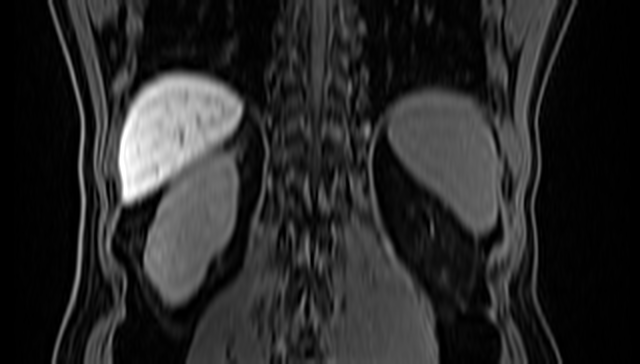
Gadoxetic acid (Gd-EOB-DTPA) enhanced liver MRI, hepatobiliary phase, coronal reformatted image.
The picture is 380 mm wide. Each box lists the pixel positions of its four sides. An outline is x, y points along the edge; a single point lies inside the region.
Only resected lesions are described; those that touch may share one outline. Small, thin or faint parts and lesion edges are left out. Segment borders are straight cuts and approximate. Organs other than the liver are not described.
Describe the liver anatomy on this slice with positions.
Segment 6 occupies outline (125, 126) (234, 126) (235, 130) (228, 141) (218, 141) (208, 151) (199, 151) (192, 161) (185, 161) (181, 170) (167, 176) (150, 196) (123, 206) (120, 188) (124, 183) (118, 153) (120, 132). Segment 7 occupies outline (171, 76) (200, 76) (203, 81) (226, 86) (241, 102) (239, 125) (126, 125) (128, 107) (134, 104) (144, 87) (153, 81) (168, 81).